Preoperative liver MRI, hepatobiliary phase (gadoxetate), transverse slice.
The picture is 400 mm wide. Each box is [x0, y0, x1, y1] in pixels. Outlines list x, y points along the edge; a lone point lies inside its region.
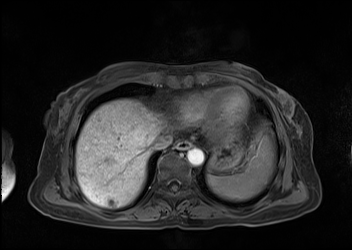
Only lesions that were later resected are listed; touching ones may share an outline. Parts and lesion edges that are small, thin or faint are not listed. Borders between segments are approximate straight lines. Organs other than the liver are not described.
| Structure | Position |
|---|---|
| segment IV | outline 120,101 135,102 144,110 153,125 152,139 147,139 95,113 102,107 |
| segment VII | outline 141,150 148,151 143,179 136,195 123,206 106,207 96,204 82,190 76,174 76,160 |
| segment VIII | outline 93,114 97,114 99,117 113,122 147,140 152,140 152,142 146,149 76,159 78,141 85,125 |
| lesion | outline 108,155 110,155 111,156 114,157 114,158 116,161 116,162 114,164 108,165 104,162 104,158; lying in segment VII; measuring 15 mm on this slice |